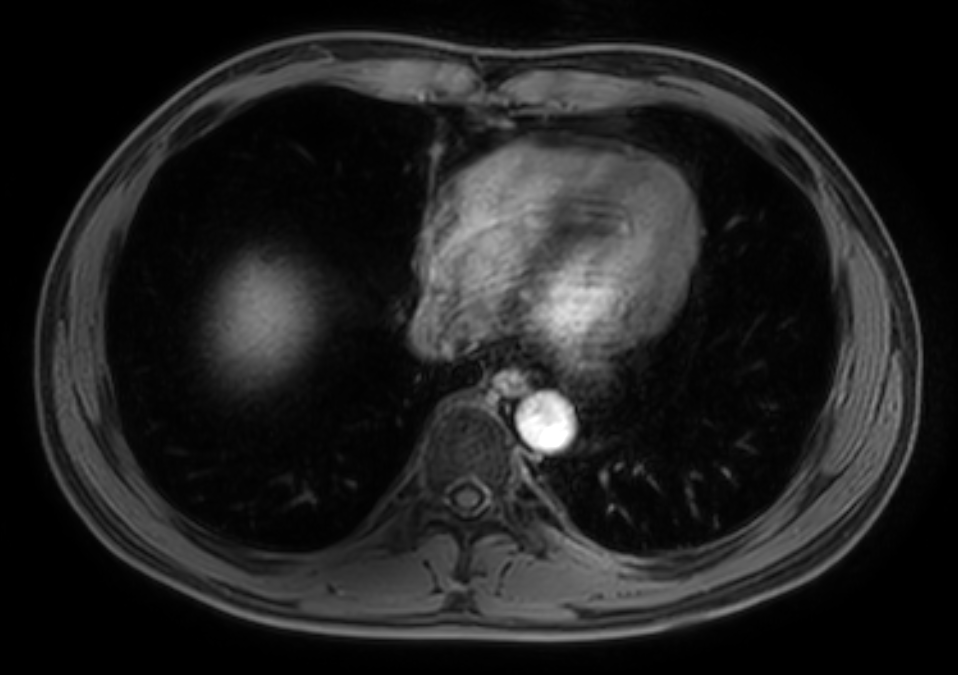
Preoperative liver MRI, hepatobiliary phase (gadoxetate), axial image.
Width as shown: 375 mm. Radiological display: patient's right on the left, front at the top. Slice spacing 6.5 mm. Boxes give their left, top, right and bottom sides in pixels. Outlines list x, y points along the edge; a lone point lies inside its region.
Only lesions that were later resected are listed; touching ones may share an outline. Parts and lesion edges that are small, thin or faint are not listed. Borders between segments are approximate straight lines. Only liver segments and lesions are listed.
{"segment VIII": "left=221, top=265, right=308, bottom=370"}